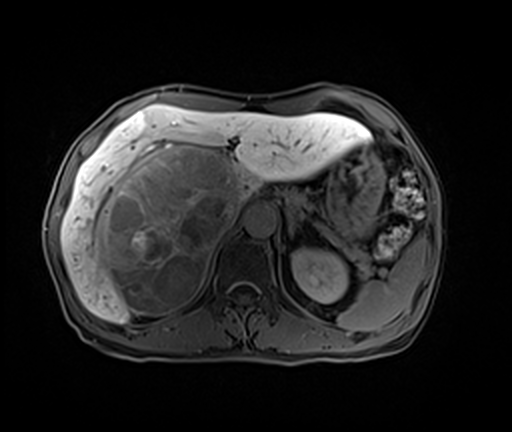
Preoperative liver MRI, hepatobiliary phase (gadoxetate), axial slice.
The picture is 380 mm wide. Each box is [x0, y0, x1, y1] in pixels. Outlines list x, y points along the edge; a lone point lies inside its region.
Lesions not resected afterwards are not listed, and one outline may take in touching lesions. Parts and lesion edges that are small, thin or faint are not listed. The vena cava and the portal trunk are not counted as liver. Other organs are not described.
{"liver": "[62, 104, 371, 323]", "spleen": "outline 420,232 425,234 425,255 421,271 411,297 397,315 373,331 357,333 332,323 338,314 345,314 352,307 360,292 372,280 385,282 390,277 392,270", "right back muscle group (paraspinal)": "[134, 308, 243, 349]", "left back muscle group (paraspinal)": "[248, 310, 353, 351]", "focal liver lesion": "[106, 146, 239, 315]; measuring 133 mm on this slice; hypointense to the surrounding liver"}